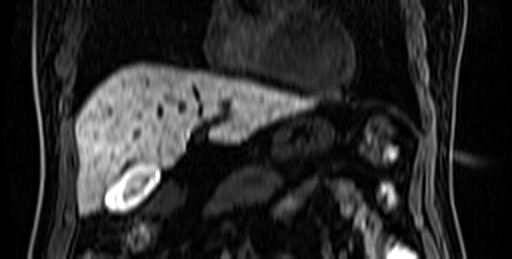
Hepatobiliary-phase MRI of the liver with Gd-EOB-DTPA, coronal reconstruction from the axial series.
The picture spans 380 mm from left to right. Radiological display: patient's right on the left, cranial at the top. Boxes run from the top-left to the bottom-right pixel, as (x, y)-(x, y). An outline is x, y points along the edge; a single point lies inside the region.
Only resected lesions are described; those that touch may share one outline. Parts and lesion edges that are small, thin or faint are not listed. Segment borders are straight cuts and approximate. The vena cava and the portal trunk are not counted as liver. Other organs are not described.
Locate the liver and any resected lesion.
The liver lies at outline (124, 65) (177, 65) (179, 69) (195, 69) (197, 73) (212, 73) (215, 77) (242, 77) (281, 93) (314, 97) (315, 104) (303, 112) (267, 120) (238, 141) (215, 141) (210, 134) (218, 124) (218, 118) (203, 120) (189, 130) (183, 152) (170, 165) (127, 161) (105, 187) (97, 209) (80, 213) (80, 150) (76, 122) (94, 90).